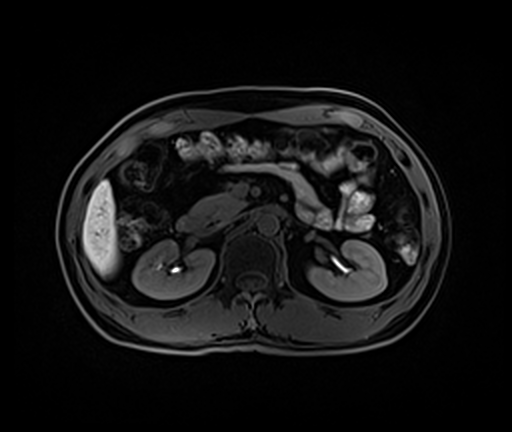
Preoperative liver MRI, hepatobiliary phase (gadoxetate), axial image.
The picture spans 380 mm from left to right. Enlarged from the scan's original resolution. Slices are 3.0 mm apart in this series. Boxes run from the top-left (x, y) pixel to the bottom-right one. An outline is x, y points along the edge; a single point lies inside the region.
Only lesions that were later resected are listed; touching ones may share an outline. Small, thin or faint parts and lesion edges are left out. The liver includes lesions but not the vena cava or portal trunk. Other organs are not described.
The liver occupies outline 104,180 111,182 115,220 115,271 109,275 98,273 84,253 84,222 88,208 96,195 96,188. The right back muscle group (paraspinal) occupies outline 206,296 217,298 217,301 221,302 222,310 233,310 240,302 247,302 247,321 243,322 237,333 223,337 156,337 140,329 134,321 136,314 181,314. The left back muscle group (paraspinal) occupies outline 280,300 313,302 318,310 326,314 365,314 373,318 373,323 349,339 292,339 270,333 268,328 262,325 260,318 256,317 260,302.
No lesion that was later resected is cut by this slice.